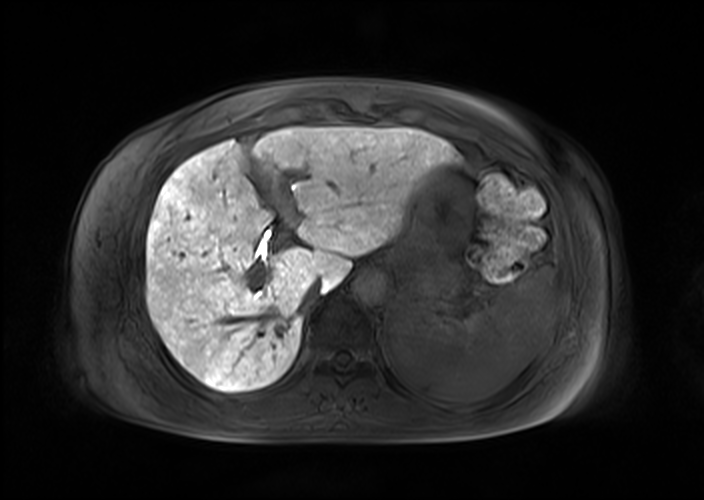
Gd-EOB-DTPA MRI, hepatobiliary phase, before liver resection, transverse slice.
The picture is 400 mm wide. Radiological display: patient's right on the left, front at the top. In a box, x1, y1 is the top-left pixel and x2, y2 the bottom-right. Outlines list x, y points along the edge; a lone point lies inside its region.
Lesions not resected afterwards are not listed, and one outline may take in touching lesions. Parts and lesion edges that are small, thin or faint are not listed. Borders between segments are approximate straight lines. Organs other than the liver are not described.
Findings:
- S1: (333, 268)
- S3: (350, 185)
- S4: (230, 186)
- S7: (246, 354)
- S8: (196, 276)
No resected lesion lies on this slice.